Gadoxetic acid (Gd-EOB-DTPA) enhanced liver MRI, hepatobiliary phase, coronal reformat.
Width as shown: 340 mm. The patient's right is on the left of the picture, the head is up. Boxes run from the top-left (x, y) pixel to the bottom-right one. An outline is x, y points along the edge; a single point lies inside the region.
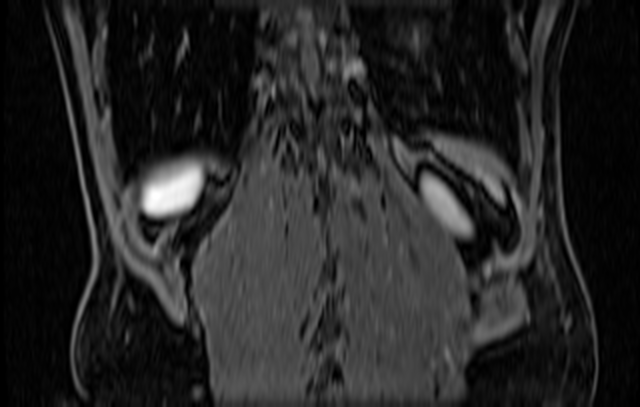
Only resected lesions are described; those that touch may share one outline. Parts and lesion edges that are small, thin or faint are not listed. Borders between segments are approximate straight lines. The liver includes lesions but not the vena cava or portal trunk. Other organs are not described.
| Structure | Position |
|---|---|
| liver | (146, 170) to (199, 214) |
| spleen | outline 445,147 456,147 459,153 476,153 479,158 484,158 491,165 491,185 501,196 495,197 488,182 481,180 478,174 467,174 464,169 458,168 452,157 445,157 |
No resected lesion lies on this slice.